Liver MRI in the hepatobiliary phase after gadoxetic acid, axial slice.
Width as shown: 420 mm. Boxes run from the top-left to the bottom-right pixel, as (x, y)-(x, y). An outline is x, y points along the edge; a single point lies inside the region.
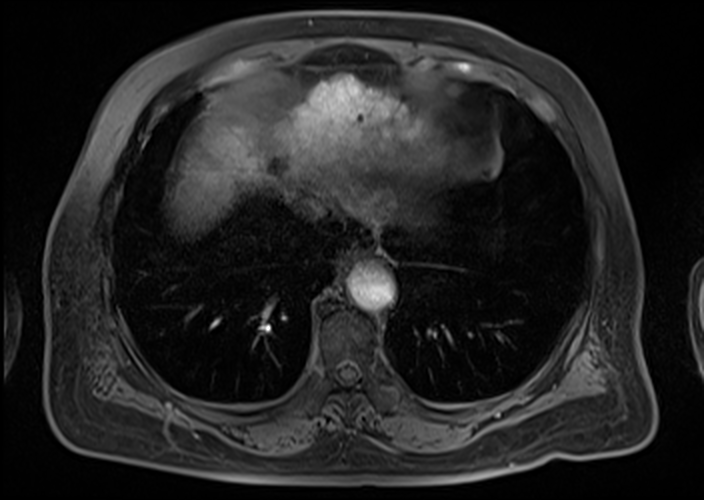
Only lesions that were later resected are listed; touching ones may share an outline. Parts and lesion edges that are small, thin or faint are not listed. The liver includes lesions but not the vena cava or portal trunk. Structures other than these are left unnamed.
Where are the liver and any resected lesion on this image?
The liver is seen at point (232, 152) and box (272, 74)-(425, 163).